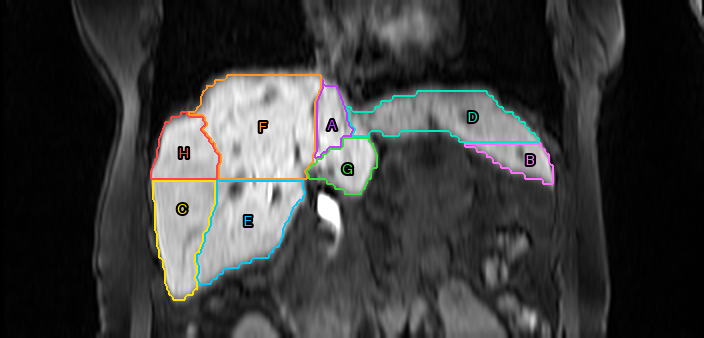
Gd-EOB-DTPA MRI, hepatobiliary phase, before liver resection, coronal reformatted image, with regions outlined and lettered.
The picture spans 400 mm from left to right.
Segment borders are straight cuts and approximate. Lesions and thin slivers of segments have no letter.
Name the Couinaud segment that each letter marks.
A: segment IV
B: segment III
C: segment VI
D: segment II
E: segment V
F: segment VIII
G: segment I
H: segment VII